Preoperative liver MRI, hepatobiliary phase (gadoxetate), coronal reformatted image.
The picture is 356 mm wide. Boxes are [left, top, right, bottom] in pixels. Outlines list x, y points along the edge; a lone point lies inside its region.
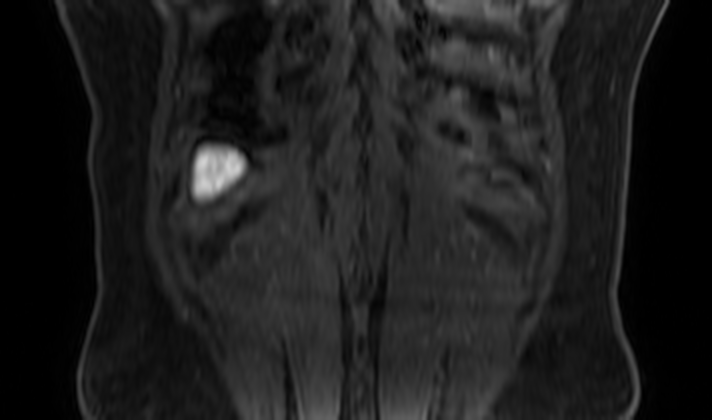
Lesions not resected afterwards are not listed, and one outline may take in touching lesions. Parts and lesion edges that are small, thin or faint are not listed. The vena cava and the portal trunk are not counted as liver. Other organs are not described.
{"liver": "[196, 148, 241, 191]"}
No resected lesion lies on this slice.